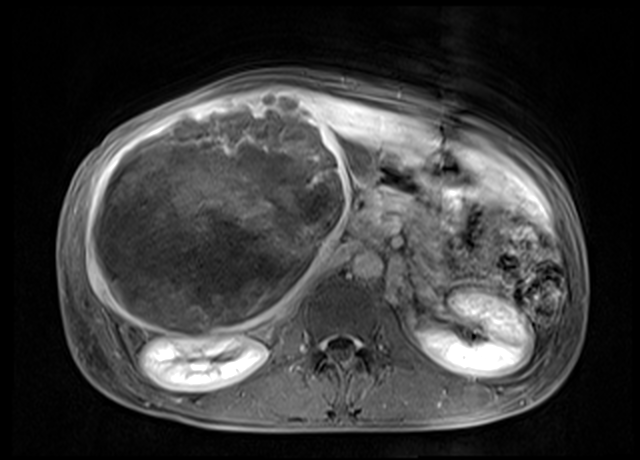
Hepatobiliary-phase MRI of the liver with Gd-EOB-DTPA, axial image.
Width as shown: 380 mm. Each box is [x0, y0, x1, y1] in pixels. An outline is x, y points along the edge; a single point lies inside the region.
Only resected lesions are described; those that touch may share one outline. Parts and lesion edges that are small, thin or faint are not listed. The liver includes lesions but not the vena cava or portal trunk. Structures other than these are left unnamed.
{"liver": "outline 266,88 325,90 372,108 429,120 445,134 443,143 431,154 443,160 443,167 431,183 424,185 415,179 412,183 377,149 336,129 339,147 351,170 349,217 329,261 293,305 275,319 245,331 168,335 134,323 100,295 86,267 88,210 104,170 130,142 170,112 and outline 474,136 489,140 525,168 557,214 555,231 538,223 521,207 510,207 497,199 468,193 450,177 456,150 464,140", "right paraspinal muscle group (erector spinae)": "(286, 396)", "left paraspinal muscle group (erector spinae)": "outline 392,374 477,384 487,390 489,401 471,413 429,421 360,421 360,412 354,409 350,397 354,380 358,376 367,376 376,388 381,388 382,380 387,380", "liver lesion": "outline 270,94 311,106 345,192 309,271 255,319 209,335 128,315 92,249 92,214 114,164 180,112 199,120 249,104 261,116 260,98; measuring 164 mm on this slice; hypointense to the surrounding liver"}